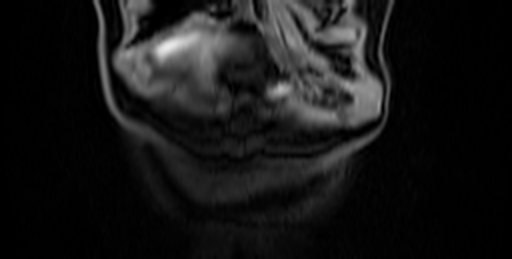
Gd-EOB-DTPA MRI, hepatobiliary phase, before liver resection, coronal reconstruction from the axial series.
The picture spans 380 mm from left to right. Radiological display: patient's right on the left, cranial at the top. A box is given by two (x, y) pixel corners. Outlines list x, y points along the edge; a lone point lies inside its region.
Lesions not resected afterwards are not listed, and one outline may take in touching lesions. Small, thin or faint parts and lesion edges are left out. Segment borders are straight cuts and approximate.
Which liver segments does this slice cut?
Couinaud segment IV.